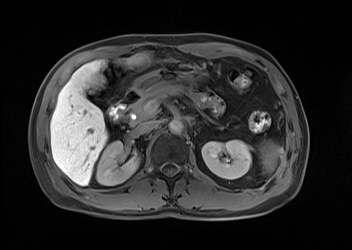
Gadoxetic acid (Gd-EOB-DTPA) enhanced liver MRI, hepatobiliary phase, transverse slice.
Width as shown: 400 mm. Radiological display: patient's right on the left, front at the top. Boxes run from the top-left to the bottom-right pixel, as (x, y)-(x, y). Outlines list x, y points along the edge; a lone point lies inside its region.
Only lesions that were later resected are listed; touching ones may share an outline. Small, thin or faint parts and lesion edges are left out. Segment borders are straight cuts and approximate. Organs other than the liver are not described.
S3 is seen at (136, 59). S4 occupies outline (98, 59) (105, 59) (107, 61) (107, 65) (103, 69) (103, 76) (105, 78) (104, 82) (86, 85) (76, 75) (73, 74) (84, 64). S5 lies at outline (71, 75) (76, 76) (84, 84) (85, 97) (102, 111) (104, 127) (107, 131) (107, 134) (50, 133) (50, 122) (57, 105) (58, 94) (69, 81). S6 is seen at outline (51, 135) (107, 135) (106, 142) (102, 147) (97, 159) (93, 163) (91, 177) (87, 185) (80, 185) (73, 181) (55, 163) (51, 150).